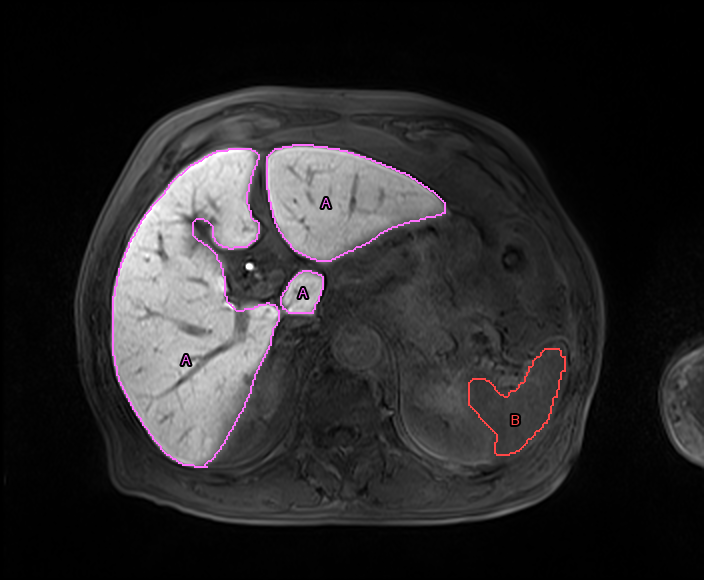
Gd-EOB-DTPA MRI, hepatobiliary phase, before liver resection, axial slice, with regions outlined and lettered.
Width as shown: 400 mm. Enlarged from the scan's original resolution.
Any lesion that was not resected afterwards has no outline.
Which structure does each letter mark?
A: liver
B: spleen